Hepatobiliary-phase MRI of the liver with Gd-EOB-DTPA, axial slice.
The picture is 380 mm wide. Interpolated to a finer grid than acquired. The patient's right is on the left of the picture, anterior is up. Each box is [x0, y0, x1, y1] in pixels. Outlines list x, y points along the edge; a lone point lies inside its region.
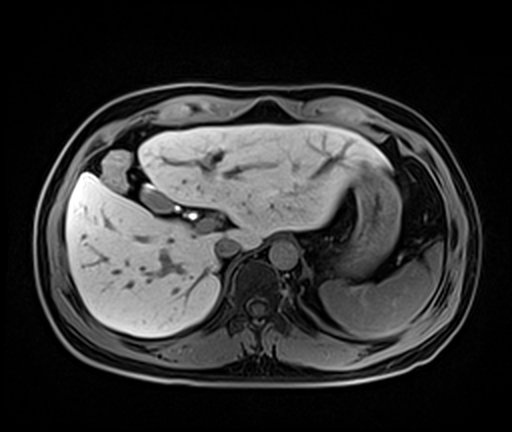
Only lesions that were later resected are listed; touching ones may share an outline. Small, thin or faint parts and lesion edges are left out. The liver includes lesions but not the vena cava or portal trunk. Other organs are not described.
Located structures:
- Liver: outline 212,124 341,126 377,148 395,173 358,179 321,227 258,235 261,245 249,251 218,239 219,295 189,327 138,337 102,323 82,303 68,257 74,182 91,172 116,198 196,234 233,230 238,226 213,207 168,197 138,161 138,142 152,132
- Spleen: outline 438,242 443,244 443,267 435,291 427,305 399,331 387,335 354,335 342,329 326,313 320,301 322,284 339,282 342,288 375,284 397,274 414,258 421,260
No resected lesion lies on this slice.